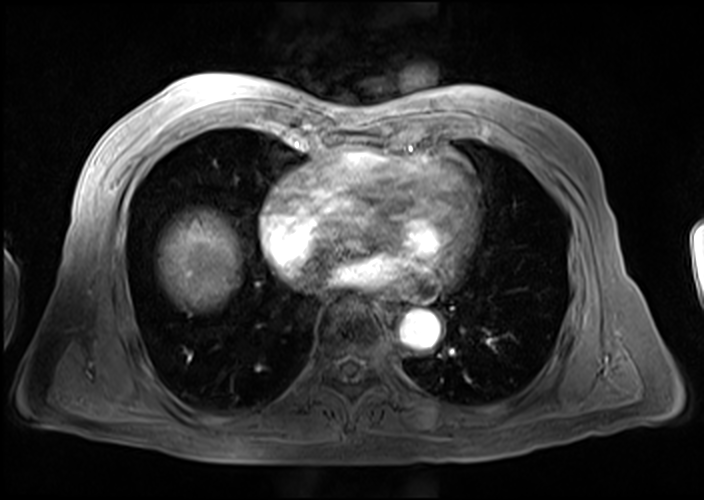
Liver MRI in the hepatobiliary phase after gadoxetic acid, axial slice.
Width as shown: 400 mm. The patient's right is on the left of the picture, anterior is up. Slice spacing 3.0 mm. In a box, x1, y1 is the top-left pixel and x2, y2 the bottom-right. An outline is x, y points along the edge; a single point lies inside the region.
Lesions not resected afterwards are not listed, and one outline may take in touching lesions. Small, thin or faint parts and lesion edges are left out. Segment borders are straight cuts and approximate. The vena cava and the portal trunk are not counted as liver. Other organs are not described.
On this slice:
- Liver: outline 188,210 203,210 227,222 237,232 243,248 243,275 235,295 227,303 205,311 180,307 160,289 154,275 154,254 160,232 178,214